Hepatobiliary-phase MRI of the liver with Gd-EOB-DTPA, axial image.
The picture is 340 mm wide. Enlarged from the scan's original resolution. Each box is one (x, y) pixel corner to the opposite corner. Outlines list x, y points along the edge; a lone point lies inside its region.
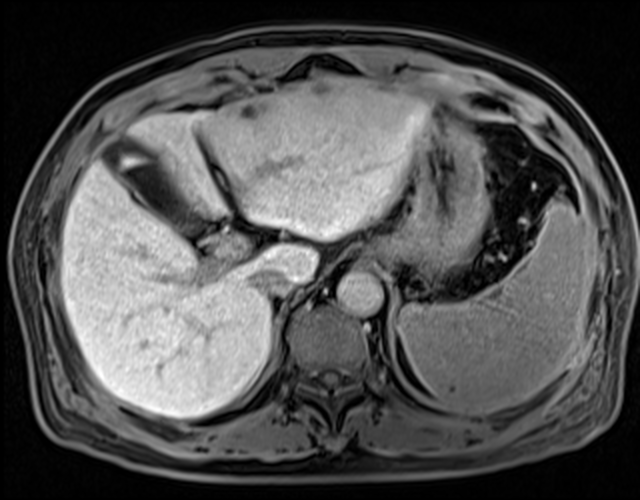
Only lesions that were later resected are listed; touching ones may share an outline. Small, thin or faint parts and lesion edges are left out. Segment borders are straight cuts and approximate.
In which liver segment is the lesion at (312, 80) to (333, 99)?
Segment 3.
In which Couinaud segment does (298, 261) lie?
Segment 1.
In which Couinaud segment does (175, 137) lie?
Segment 4.
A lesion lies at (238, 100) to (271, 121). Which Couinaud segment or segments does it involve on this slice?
Segment 3.
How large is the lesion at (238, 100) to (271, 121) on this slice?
About 19 mm.
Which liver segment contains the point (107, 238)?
Segment 5.
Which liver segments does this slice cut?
Segments 1, 3, 4, 5 and 6.